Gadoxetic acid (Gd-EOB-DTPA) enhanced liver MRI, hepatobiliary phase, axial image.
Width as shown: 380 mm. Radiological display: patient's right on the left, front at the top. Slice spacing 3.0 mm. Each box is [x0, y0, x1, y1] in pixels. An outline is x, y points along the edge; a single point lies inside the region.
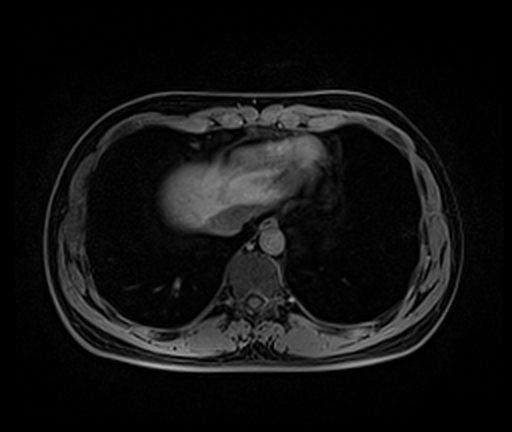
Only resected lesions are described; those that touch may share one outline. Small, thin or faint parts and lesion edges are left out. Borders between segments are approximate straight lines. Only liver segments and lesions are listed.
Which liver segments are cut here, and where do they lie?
Couinaud segment II lies at outline 238,176 247,176 255,180 265,190 265,197 255,201 238,201. Couinaud segment IV: outline 198,166 219,166 222,170 235,174 237,176 237,201 226,205. Couinaud segment VIII lies at outline 184,166 197,166 225,204 225,207 208,217 201,225 174,223 166,215 162,205 162,190 166,180.